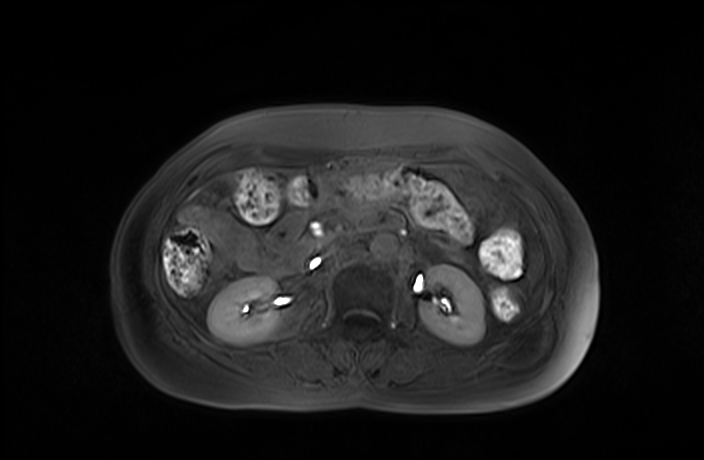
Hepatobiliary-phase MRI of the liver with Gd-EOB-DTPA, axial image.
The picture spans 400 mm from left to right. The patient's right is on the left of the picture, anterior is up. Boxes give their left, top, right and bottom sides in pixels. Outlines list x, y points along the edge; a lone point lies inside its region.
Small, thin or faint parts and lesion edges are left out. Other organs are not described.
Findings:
- Right paraspinal muscle group (erector spinae): (282, 366)
- Left paraspinal muscle group (erector spinae): (398, 362)